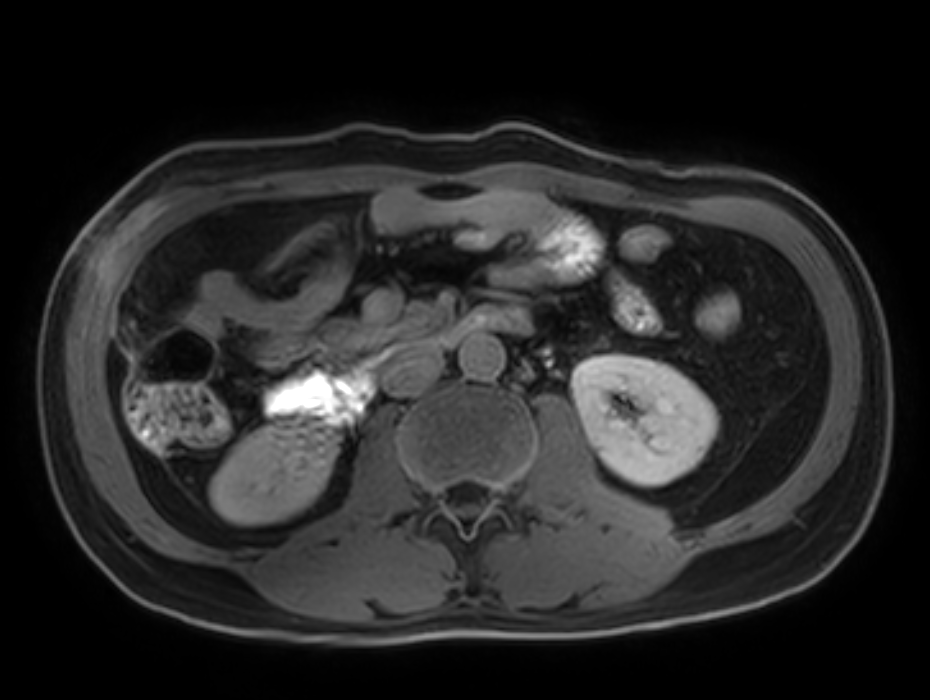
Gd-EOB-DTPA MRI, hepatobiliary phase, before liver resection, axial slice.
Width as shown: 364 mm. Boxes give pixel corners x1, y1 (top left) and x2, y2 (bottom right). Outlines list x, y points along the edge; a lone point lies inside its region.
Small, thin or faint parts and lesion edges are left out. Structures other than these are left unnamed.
The right paraspinal musculature occupies x1=252 y1=516 x2=455 y2=621. The left paraspinal musculature lies at x1=484 y1=512 x2=679 y2=608.